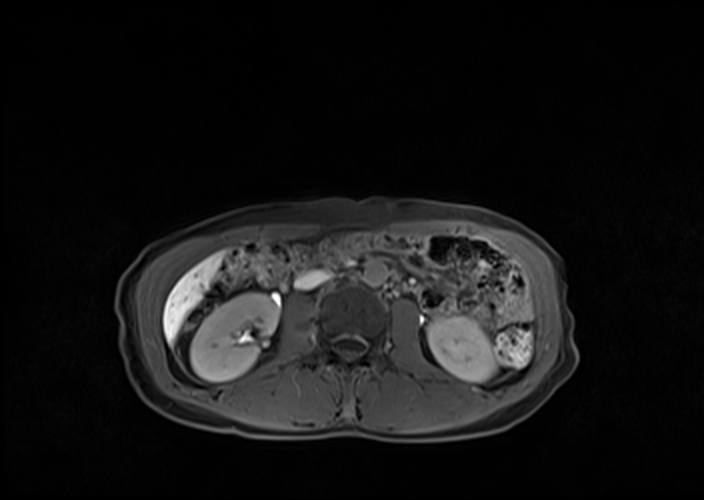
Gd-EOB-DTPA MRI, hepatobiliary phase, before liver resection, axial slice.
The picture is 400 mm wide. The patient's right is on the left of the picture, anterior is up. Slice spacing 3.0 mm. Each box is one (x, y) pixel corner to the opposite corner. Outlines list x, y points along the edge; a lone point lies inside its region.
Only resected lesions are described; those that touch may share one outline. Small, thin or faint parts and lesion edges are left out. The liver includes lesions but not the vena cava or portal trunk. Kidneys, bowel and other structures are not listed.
The liver lies at outline 214,250 225,250 221,263 209,278 209,285 203,290 203,295 197,305 187,308 183,321 175,330 175,339 166,339 166,330 164,329 166,298 172,293 180,278 196,262 203,260. Right paraspinal musculature: (218, 370) to (337, 421). The left paraspinal musculature is seen at (356, 374) to (481, 425).